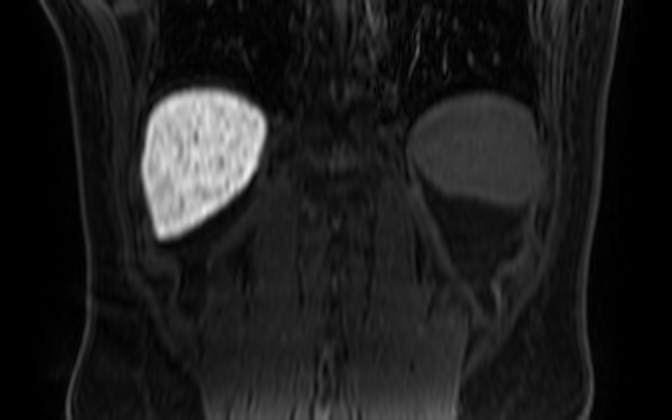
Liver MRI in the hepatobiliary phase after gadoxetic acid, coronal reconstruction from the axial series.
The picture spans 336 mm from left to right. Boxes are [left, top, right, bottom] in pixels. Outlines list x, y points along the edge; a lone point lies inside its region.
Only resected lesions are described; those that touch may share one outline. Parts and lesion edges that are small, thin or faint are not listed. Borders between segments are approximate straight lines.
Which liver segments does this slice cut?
Segments VI and VII.
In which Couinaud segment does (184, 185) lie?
Segment VI.
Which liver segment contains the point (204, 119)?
Segment VII.